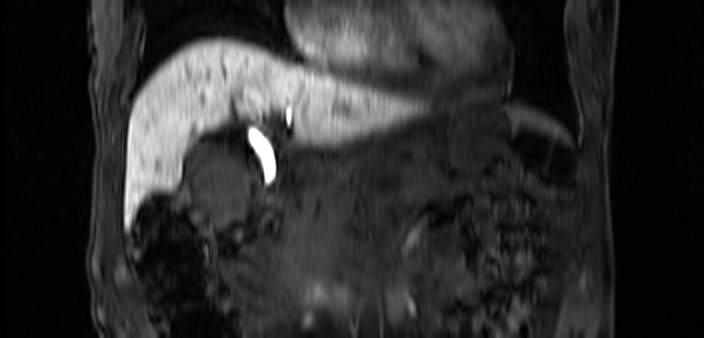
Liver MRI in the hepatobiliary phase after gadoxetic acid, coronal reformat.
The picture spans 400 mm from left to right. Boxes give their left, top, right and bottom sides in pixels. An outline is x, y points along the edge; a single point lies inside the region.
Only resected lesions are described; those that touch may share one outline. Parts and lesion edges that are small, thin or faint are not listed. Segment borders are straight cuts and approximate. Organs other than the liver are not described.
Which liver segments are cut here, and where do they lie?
Couinaud segment II lies at left=294, top=74, right=429, bottom=126. Couinaud segment III lies at left=294, top=127, right=391, bottom=142. Couinaud segment IV is seen at left=230, top=42, right=307, bottom=126. Couinaud segment V lies at box left=124, top=143, right=189, bottom=231 and point (224, 192). Couinaud segment VIII is seen at left=128, top=37, right=237, bottom=142. The hepatic lesion lies at left=188, top=153, right=253, bottom=221, in Couinaud segment V, longest diameter 42 mm here, hypointense to the surrounding liver.